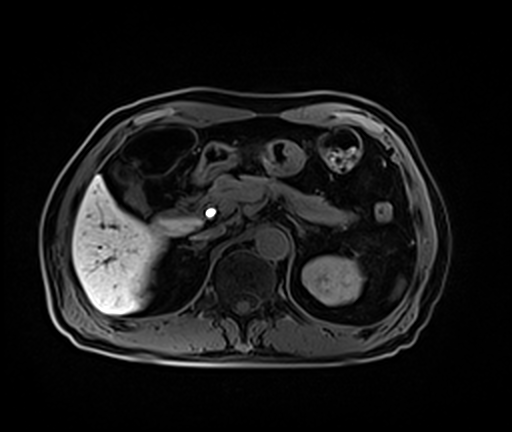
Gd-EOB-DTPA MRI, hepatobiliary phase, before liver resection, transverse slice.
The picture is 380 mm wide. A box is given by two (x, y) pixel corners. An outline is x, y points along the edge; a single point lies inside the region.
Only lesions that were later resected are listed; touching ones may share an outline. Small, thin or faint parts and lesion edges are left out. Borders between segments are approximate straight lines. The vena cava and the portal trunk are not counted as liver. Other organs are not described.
The liver occupies (72, 176)-(159, 313). The right paraspinal muscle group lies at (128, 312)-(239, 349). Left paraspinal muscle group: (248, 314)-(363, 353).